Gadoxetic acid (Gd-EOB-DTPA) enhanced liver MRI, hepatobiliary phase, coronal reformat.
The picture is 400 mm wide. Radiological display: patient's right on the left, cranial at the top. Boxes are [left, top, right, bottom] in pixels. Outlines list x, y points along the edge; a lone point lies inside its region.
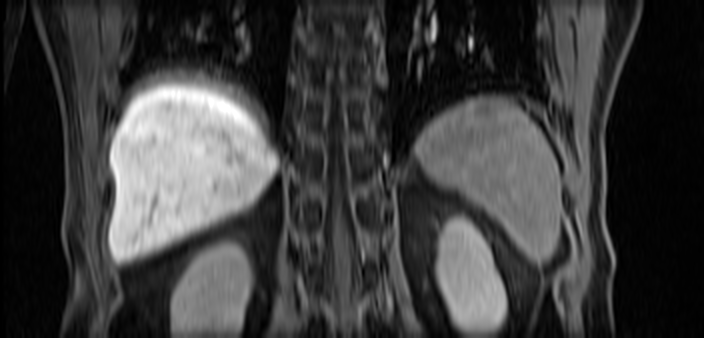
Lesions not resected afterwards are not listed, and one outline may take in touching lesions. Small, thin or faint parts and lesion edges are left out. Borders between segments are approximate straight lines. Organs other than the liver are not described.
{"S6": "outline 110,153 278,153 279,167 258,200 244,210 237,210 234,216 224,216 218,226 189,231 180,242 161,247 150,258 131,258 128,263 115,263 108,246 110,217 116,199", "S7": "outline 159,79 200,79 211,90 224,90 227,95 244,100 247,109 271,138 275,152 110,152 110,143 114,141 114,133 128,101 137,90 148,90"}
No lesion that was later resected is cut by this slice.